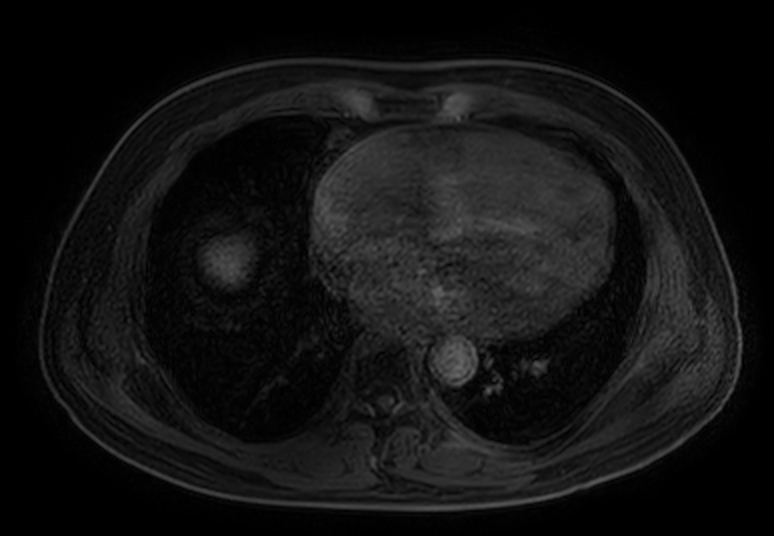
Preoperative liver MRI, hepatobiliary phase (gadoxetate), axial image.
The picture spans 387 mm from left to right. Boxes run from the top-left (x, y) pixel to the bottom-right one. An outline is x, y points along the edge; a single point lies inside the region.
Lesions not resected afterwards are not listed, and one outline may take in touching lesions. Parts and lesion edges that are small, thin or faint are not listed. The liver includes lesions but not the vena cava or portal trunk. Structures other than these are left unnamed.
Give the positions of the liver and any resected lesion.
Liver: (210, 236) to (261, 281).